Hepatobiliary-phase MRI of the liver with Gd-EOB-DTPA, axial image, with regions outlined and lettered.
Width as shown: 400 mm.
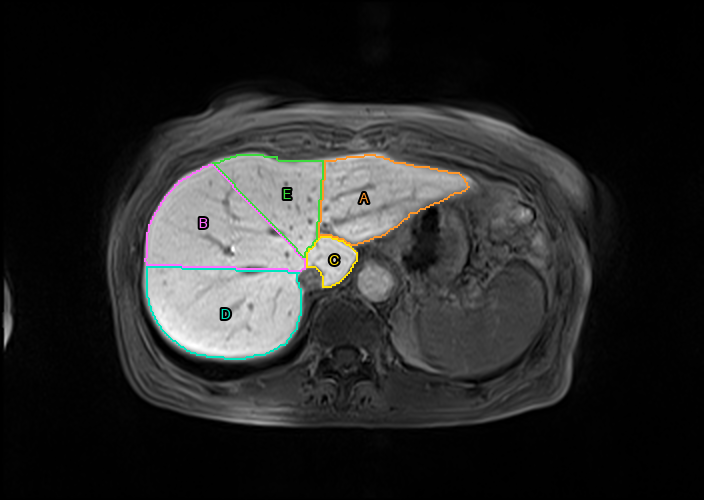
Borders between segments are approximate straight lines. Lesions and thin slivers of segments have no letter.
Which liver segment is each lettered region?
A: segment II
B: segment VIII
C: segment I
D: segment VII
E: segment IV